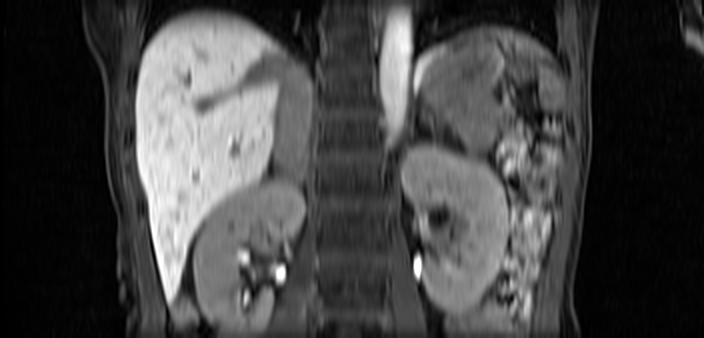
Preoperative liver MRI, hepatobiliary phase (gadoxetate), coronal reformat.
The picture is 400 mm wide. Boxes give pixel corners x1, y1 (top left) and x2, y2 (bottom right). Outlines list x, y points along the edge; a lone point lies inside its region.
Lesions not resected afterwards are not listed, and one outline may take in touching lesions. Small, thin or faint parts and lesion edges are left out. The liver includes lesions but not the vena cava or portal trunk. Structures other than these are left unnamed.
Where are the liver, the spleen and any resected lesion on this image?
The liver occupies x1=136 y1=11 x2=287 y2=305. The spleen lies at x1=540 y1=74 x2=557 y2=105.
No lesion that was later resected is cut by this slice.